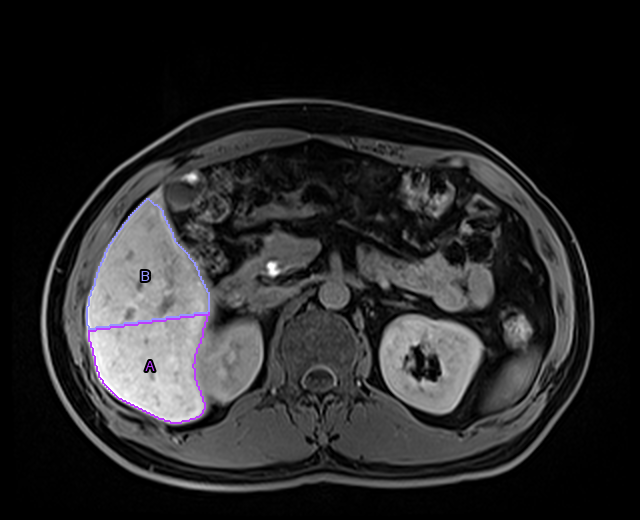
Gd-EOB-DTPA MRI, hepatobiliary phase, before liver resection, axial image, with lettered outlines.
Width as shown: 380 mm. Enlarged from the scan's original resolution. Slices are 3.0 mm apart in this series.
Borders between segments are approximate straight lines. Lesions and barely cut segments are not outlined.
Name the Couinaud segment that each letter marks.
A: segment 6
B: segment 5